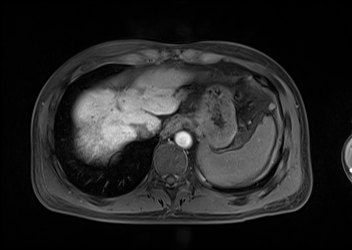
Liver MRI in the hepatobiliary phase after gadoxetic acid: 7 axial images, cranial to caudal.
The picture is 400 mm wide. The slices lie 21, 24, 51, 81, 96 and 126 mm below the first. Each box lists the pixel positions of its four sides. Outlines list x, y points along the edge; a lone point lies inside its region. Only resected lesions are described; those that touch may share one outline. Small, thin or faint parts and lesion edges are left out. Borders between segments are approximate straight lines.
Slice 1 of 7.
Cuts S1, S2, S4, S7 and S8.
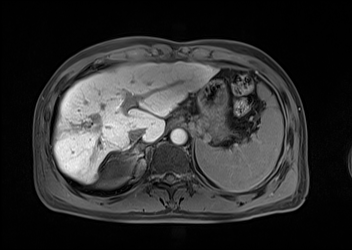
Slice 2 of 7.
Cuts S1, S2, S4, S7 and S8. Liver lesion at left=91, top=112, right=101, bottom=122, in S8, longest diameter 13 mm here, hypointense to the surrounding liver.
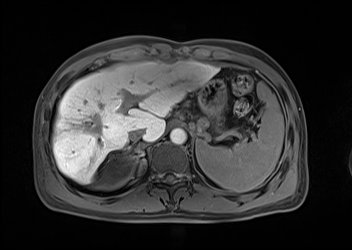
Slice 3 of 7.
Cuts S1, S2, S4, S7 and S8. Liver lesion at left=92, top=112, right=101, bottom=122, lying in S8, measuring 13 mm on this slice, hypointense to the surrounding liver.
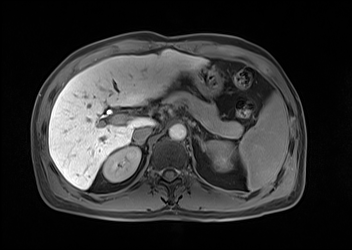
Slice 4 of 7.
Cuts S1, S3, S4, S5 and S6.
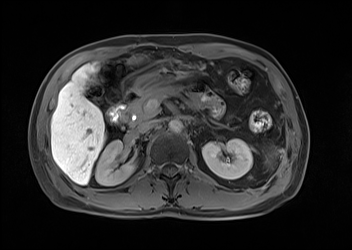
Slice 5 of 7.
Cuts S4, S5 and S6.
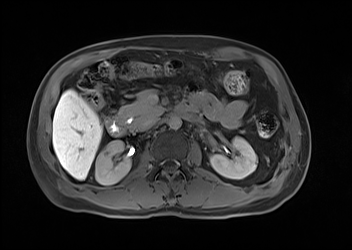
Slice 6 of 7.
Cuts S5 and S6.
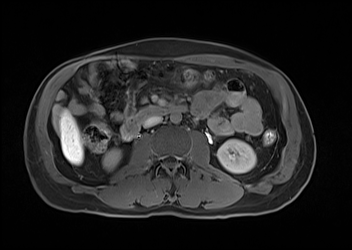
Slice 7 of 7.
Cuts the liver.
Impression: liver lesion in S8, up to 13 mm across; later resected.